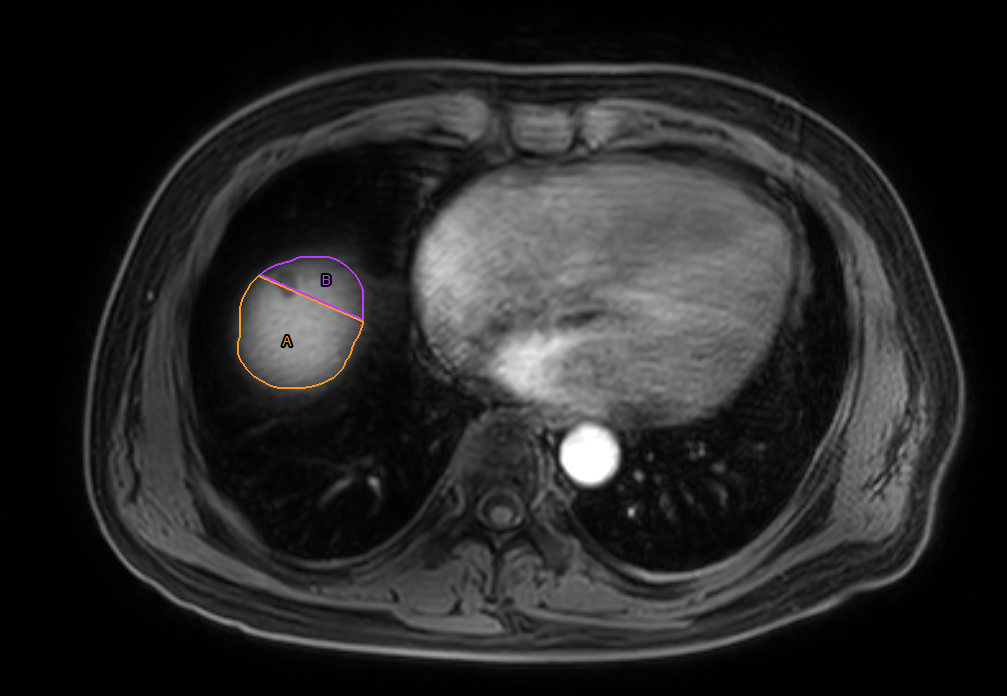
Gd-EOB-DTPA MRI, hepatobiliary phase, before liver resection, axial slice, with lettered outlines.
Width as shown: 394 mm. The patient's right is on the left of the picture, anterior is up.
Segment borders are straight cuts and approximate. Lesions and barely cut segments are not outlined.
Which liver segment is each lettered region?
A: segment VIII
B: segment IV